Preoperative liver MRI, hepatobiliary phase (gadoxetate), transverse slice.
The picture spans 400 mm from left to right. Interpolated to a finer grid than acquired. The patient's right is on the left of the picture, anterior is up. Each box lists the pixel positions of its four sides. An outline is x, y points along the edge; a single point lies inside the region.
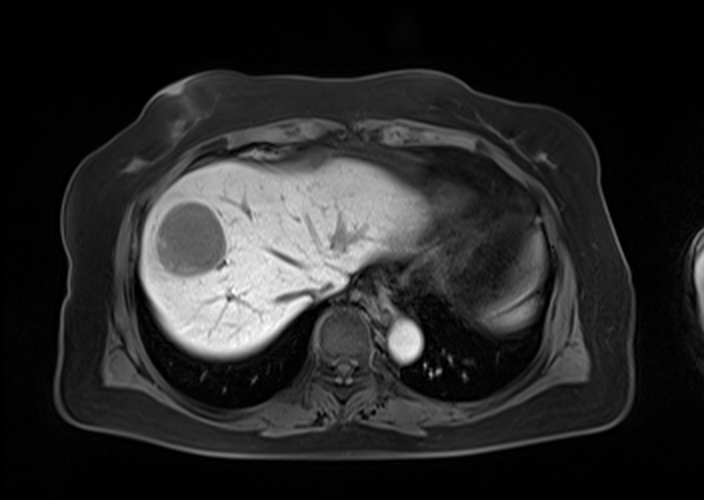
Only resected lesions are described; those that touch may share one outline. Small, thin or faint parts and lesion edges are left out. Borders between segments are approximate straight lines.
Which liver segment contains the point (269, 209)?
S4.
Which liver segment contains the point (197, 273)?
S8.
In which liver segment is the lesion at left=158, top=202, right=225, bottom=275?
S8.
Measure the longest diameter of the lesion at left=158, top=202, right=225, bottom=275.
About 44 mm.
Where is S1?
Outline (322, 266) (337, 268) (345, 272) (347, 274) (345, 285) (341, 289) (332, 289) (329, 285) (314, 285) (312, 274).
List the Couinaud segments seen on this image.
S1, S2, S4, S7 and S8.
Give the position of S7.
Outline (298, 296) (305, 298) (305, 305) (271, 337) (249, 351) (233, 355) (200, 353) (174, 337).
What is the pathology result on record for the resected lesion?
Hepatocellular carcinoma.